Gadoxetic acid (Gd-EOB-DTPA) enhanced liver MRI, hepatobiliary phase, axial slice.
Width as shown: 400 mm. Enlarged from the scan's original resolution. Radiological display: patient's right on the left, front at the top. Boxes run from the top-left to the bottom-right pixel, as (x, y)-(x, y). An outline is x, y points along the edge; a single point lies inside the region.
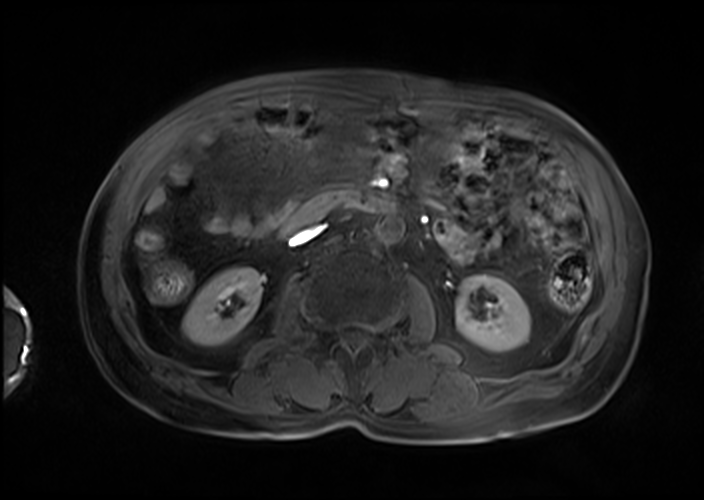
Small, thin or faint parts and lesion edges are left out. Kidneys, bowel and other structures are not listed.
The right back muscle group (paraspinal) occupies (232, 354)-(345, 411). Left back muscle group (paraspinal): (366, 352)-(479, 421).